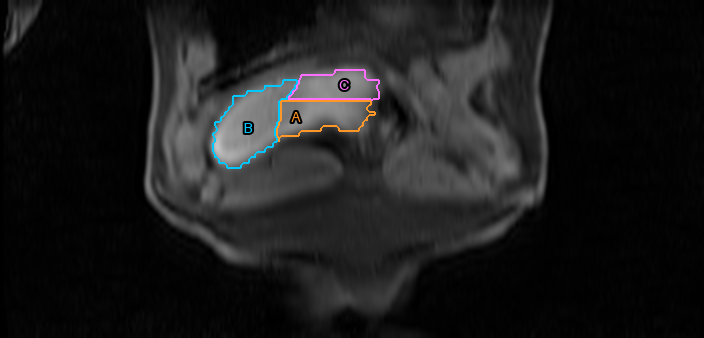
Hepatobiliary-phase MRI of the liver with Gd-EOB-DTPA, coronal reformat, with regions outlined and lettered.
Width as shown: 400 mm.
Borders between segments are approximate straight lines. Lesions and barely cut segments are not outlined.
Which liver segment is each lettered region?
A: Couinaud segment III
B: Couinaud segment IV
C: Couinaud segment II